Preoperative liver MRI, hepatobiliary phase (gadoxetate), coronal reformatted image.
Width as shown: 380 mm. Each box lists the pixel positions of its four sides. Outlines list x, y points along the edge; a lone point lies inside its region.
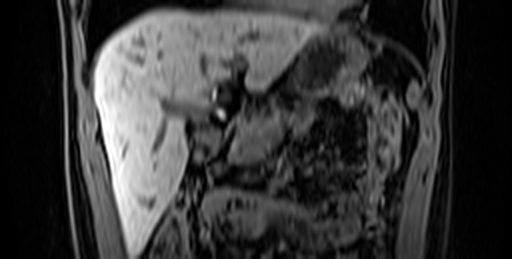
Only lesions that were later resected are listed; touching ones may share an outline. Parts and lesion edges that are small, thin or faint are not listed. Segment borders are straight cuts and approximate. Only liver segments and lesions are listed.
Couinaud segment II is seen at (267, 35). Couinaud segment III lies at (260, 74). Couinaud segment IV: (222, 28). Couinaud segment V: (147, 148). Couinaud segment VIII lies at (157, 62).
No resected lesion lies on this slice.